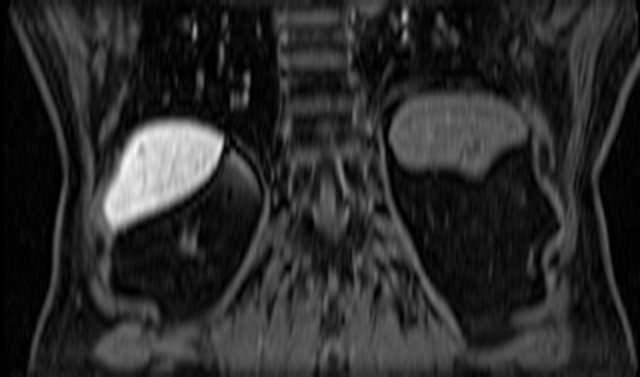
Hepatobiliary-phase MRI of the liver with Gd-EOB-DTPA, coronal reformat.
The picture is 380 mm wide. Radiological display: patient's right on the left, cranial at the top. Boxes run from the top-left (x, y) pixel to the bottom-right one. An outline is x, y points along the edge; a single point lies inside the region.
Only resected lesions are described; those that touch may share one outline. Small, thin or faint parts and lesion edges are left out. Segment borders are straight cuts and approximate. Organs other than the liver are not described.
{"segment VI": "(147, 182)", "segment VII": "(172, 135)"}